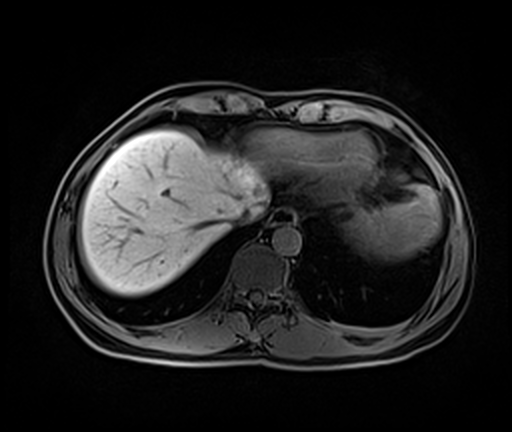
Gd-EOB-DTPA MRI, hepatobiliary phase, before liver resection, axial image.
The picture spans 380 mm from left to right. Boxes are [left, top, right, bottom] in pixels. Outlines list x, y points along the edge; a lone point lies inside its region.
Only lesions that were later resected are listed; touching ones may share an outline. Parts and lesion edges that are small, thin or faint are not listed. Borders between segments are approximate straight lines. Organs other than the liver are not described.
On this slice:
- Couinaud segment II: (251, 188)
- Couinaud segment IV: (218, 172)
- Couinaud segment VII: (127, 264)
- Couinaud segment VIII: (135, 190)